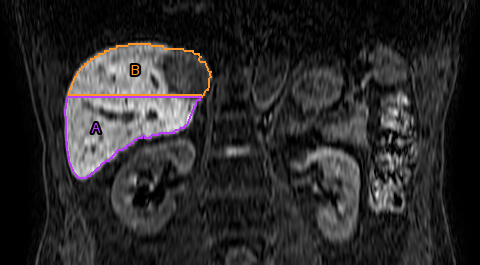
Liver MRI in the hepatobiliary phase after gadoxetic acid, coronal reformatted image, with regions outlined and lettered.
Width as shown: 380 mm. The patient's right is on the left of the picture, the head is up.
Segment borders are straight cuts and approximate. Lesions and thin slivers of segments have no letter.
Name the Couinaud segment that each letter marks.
A: S6
B: S7